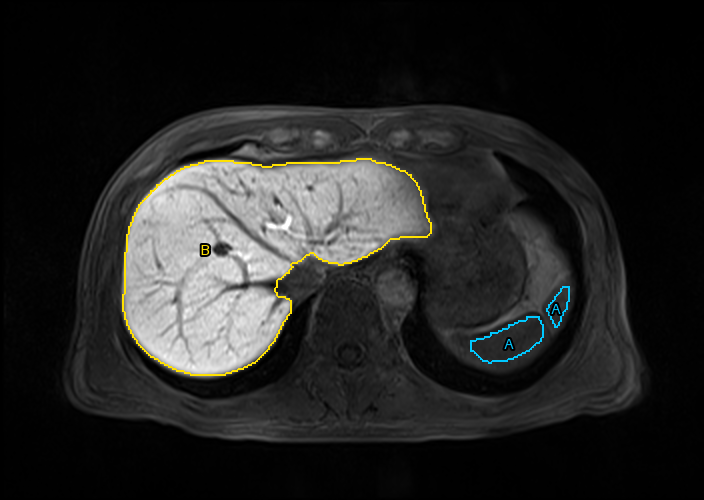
Hepatobiliary-phase MRI of the liver with Gd-EOB-DTPA, axial image, with regions outlined and lettered.
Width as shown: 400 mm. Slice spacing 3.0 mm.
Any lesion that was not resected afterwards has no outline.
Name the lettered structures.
A: spleen
B: liver